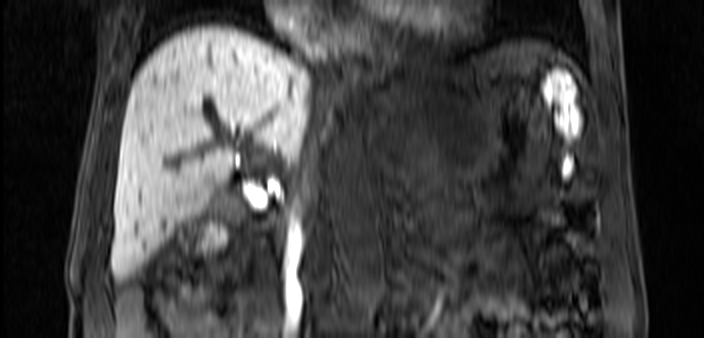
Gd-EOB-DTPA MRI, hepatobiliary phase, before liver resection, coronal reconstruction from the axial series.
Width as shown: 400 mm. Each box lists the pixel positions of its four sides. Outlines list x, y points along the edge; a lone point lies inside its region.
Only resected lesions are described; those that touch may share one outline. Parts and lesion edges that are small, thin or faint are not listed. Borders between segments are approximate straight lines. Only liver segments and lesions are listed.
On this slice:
- S2: (415, 126)
- S3: (403, 171)
- S5: left=110, top=169, right=229, bottom=284
- S8: left=116, top=21, right=309, bottom=168
- Focal liver lesion: left=372, top=95, right=491, bottom=184; located in S2 with extension into S3; longest diameter 68 mm here